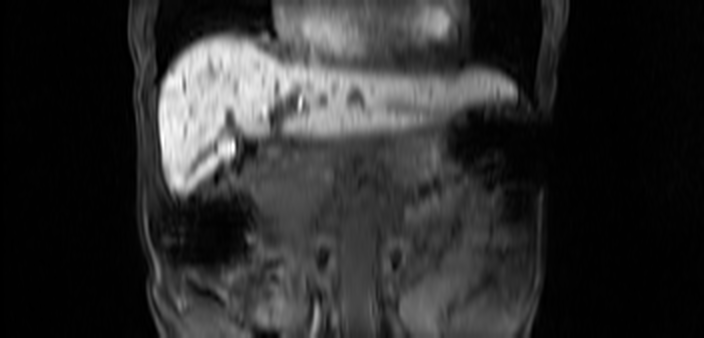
Hepatobiliary-phase MRI of the liver with Gd-EOB-DTPA, coronal reconstruction from the axial series.
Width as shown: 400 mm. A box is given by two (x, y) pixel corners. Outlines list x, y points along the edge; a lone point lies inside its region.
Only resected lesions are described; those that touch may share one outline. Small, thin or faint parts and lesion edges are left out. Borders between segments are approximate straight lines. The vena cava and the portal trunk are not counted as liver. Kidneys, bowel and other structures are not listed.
{"liver": "outline (219, 32) (236, 32) (271, 58) (314, 68) (488, 69) (511, 80) (515, 98) (500, 105) (483, 99) (462, 115) (439, 115) (414, 136) (285, 136) (282, 115) (267, 117) (268, 136) (221, 126) (213, 146) (183, 175) (185, 188) (170, 194) (156, 120) (158, 85) (184, 48)"}